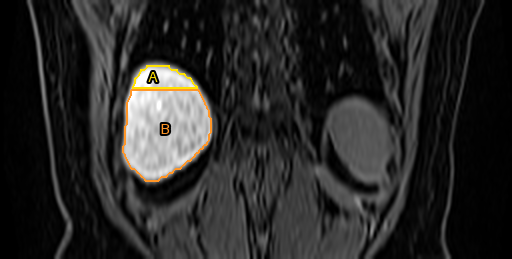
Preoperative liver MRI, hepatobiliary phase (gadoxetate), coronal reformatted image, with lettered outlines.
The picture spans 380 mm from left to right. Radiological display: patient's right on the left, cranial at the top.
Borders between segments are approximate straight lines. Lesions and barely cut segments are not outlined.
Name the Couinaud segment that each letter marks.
A: segment VII
B: segment VI